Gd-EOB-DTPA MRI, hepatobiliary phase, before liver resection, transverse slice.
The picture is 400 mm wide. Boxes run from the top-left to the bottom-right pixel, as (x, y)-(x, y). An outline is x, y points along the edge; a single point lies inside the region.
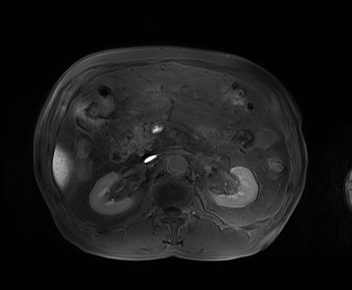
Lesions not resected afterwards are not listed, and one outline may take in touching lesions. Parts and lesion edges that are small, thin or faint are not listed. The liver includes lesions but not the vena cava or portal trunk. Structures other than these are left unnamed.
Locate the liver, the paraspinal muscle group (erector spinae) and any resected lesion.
The liver lies at outline (56, 147) (58, 147) (64, 153) (68, 164) (68, 175) (62, 185) (57, 181) (53, 172) (53, 159). The right paraspinal muscle group (erector spinae) is seen at outline (142, 223) (152, 224) (155, 235) (157, 234) (158, 228) (166, 227) (169, 236) (167, 240) (163, 242) (164, 247) (157, 250) (140, 249) (123, 251) (105, 247) (99, 242) (100, 238) (125, 234) (129, 230). The left paraspinal muscle group (erector spinae) lies at outline (195, 220) (211, 223) (218, 227) (221, 232) (230, 229) (246, 233) (250, 241) (243, 247) (227, 252) (184, 249) (184, 242) (180, 240) (179, 232) (183, 227) (188, 226) (189, 231) (193, 233).